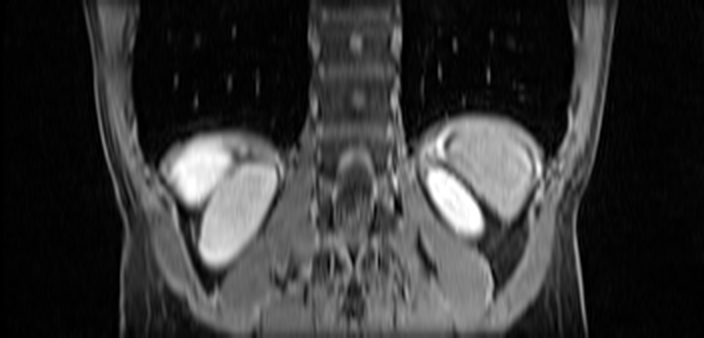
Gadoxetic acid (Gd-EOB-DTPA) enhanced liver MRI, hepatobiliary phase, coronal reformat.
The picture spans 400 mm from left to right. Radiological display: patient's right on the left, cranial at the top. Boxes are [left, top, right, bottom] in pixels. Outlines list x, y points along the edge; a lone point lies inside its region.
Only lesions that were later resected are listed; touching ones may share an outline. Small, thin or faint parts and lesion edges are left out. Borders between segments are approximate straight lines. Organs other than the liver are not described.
Segment VI (right posterior section, inferior) lies at [172, 142, 235, 205].
No resected lesion lies on this slice.